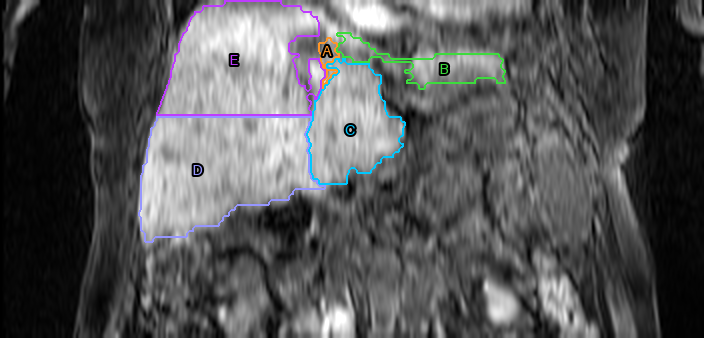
Gadoxetic acid (Gd-EOB-DTPA) enhanced liver MRI, hepatobiliary phase, coronal reconstruction from the axial series, with regions outlined and lettered.
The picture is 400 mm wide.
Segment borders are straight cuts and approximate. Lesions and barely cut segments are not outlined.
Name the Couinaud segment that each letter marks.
A: segment IV (left medial section)
B: segment II (left lateral section, superior)
C: segment I (caudate lobe)
D: segment V (right anterior section, inferior)
E: segment VIII (right anterior section, superior)